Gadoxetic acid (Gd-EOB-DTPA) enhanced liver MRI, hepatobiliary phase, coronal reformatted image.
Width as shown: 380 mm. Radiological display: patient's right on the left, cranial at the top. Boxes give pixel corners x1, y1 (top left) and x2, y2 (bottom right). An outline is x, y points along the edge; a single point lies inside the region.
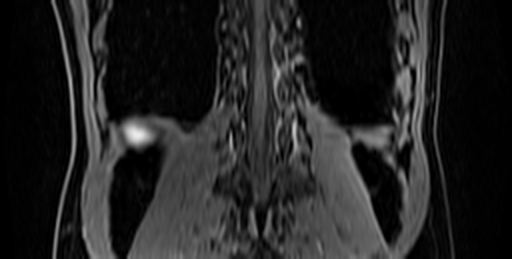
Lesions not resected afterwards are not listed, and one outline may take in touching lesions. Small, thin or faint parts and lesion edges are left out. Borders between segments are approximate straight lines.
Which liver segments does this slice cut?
Segment VI.